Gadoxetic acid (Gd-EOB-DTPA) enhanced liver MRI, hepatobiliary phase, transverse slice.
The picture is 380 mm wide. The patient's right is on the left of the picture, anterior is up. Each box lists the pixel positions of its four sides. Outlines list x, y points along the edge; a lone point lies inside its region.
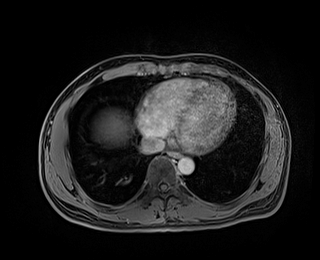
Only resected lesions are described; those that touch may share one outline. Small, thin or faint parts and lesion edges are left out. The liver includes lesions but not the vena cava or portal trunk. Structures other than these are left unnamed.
Located structures:
- Liver: left=100, top=112, right=124, bottom=140
No lesion that was later resected is cut by this slice.